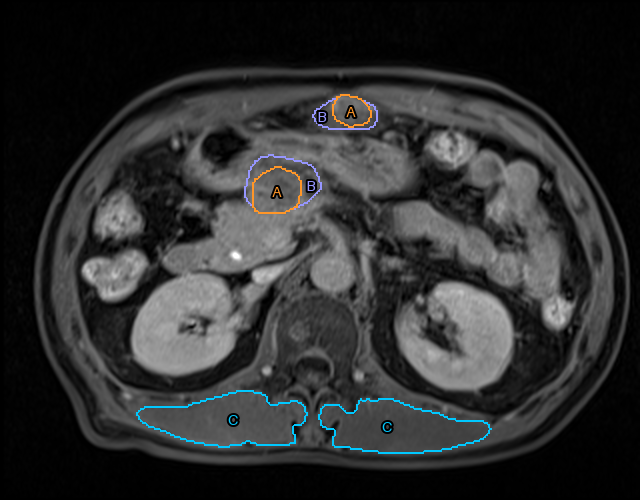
Preoperative liver MRI, hepatobiliary phase (gadoxetate), axial slice, with lettered outlines.
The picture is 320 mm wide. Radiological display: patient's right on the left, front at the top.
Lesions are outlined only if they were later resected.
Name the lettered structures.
A: focal liver lesion (later resected)
B: liver
C: paraspinal musculature